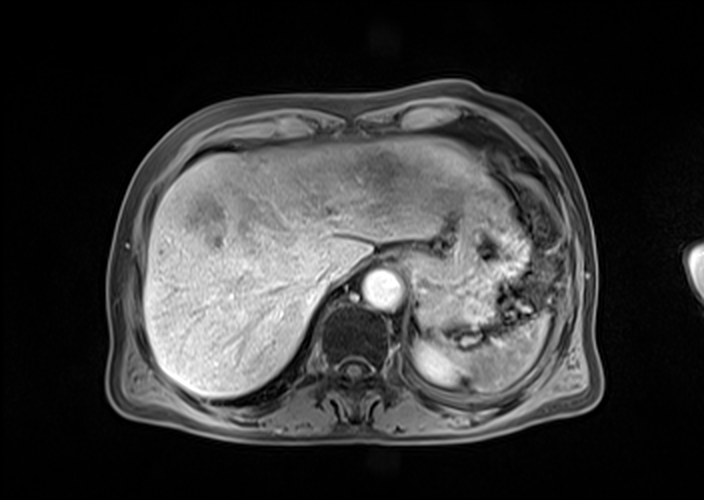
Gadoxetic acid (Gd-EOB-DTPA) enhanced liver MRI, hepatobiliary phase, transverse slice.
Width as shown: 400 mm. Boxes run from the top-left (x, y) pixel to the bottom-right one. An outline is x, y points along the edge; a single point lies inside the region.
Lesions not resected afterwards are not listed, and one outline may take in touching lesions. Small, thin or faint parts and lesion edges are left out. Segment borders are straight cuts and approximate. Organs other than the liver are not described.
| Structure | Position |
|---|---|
| S1 | outline 330,236 349,236 365,240 373,246 373,251 362,257 343,275 334,275 329,269 324,269 316,257 318,246 |
| S2 | (318, 138) to (475, 243) |
| S4 | outline 278,148 317,150 329,237 317,246 315,255 184,177 192,166 210,156 241,156 |
| S7 | outline 314,280 323,284 323,291 297,347 261,385 237,395 202,395 176,381 160,367 146,322 |
| S8 | outline 182,176 313,254 323,268 319,279 146,321 146,282 154,218 168,190 |
| liver lesion | (188, 194) to (225, 247); lying in S8; measuring 32 mm on this slice; darker than the surrounding parenchyma |